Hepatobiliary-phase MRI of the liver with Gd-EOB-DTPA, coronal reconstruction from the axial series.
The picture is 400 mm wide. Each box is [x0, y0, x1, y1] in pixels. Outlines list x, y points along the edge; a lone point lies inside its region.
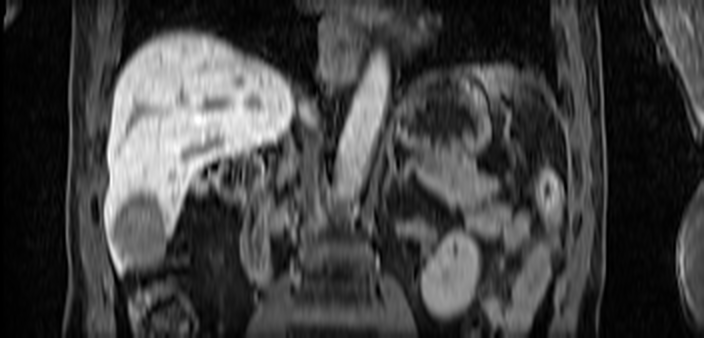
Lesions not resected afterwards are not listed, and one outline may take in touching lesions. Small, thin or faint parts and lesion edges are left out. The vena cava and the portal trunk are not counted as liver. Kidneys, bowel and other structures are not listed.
The liver lies at [104, 32, 291, 279]. The lesion lies at [112, 190, 167, 268], measuring 45 mm on this slice, hypointense relative to the liver.